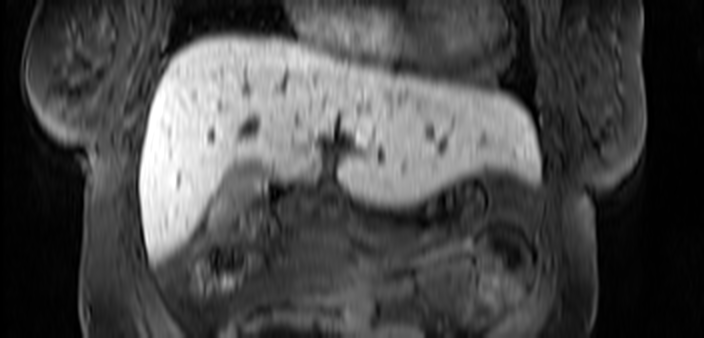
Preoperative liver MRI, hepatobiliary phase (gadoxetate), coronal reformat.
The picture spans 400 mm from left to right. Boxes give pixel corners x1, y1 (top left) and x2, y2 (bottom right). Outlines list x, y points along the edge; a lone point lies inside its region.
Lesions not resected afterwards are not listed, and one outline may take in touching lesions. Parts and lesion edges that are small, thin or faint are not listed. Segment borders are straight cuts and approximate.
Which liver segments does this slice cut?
Segments II, III, IV, V and VIII.
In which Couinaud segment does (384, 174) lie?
Segment III.